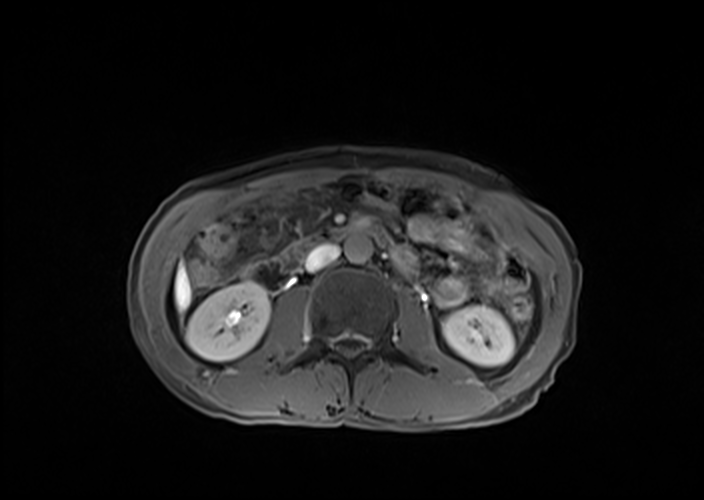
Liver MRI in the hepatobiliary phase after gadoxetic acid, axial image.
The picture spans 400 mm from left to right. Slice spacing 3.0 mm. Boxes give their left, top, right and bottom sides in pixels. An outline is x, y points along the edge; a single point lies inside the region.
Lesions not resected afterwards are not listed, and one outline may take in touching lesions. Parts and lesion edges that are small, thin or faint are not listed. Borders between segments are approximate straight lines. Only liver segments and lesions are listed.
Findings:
- Segment 6: left=176, top=272, right=191, bottom=309
No resected lesion lies on this slice.